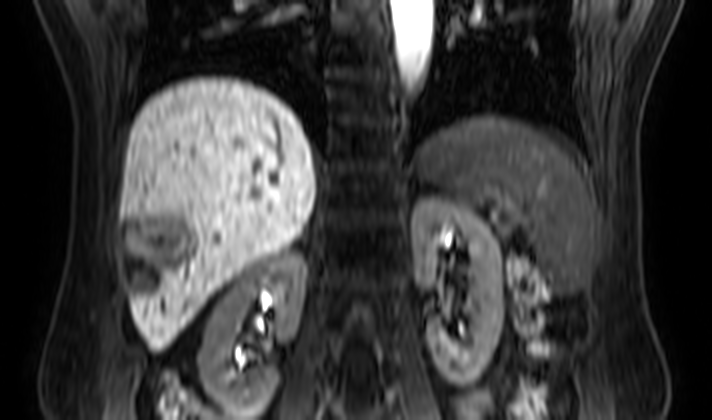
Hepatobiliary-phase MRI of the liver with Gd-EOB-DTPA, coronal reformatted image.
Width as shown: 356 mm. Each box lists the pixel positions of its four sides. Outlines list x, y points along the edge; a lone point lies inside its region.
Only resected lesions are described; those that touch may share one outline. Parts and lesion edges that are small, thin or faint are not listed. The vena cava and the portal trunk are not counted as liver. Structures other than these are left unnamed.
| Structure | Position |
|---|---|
| liver | outline (201, 76) (242, 80) (268, 92) (289, 109) (309, 145) (315, 194) (301, 230) (286, 247) (247, 263) (225, 279) (168, 343) (151, 347) (134, 318) (122, 265) (118, 262) (120, 249) (114, 246) (122, 226) (128, 145) (142, 109) (153, 96) (173, 84) (198, 80) |
| spleen | outline (469, 116) (514, 116) (544, 132) (587, 181) (595, 250) (572, 295) (528, 242) (536, 225) (524, 203) (504, 191) (473, 199) (454, 186) (453, 176) (476, 166) (468, 147) (447, 149) (439, 161) (444, 179) (424, 166) (422, 149) |
| liver lesion | outline (135, 208) (182, 208) (188, 212) (191, 250) (197, 253) (178, 271) (167, 271) (148, 299) (134, 298) (118, 246) (122, 221); 51 mm across on this slice; hypointense relative to the liver |